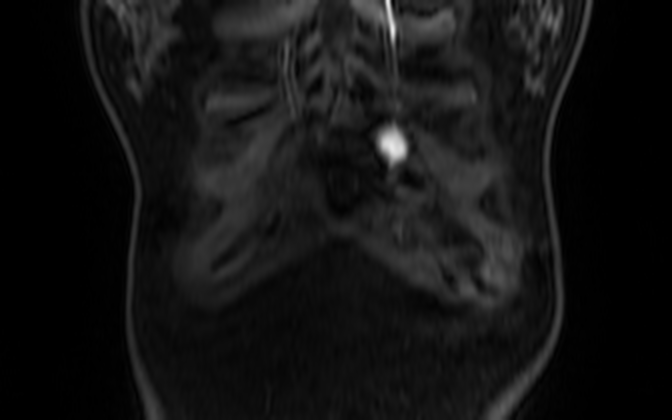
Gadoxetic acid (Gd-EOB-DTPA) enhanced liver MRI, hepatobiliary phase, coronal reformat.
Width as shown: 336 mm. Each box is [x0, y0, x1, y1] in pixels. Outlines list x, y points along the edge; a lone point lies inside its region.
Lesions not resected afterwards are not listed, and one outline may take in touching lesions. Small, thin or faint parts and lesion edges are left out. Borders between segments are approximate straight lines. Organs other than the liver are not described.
Segment 3 lies at outline 385,132 396,132 399,136 404,132 409,137 407,141 407,150 409,154 404,159 386,158 386,153 380,146 380,141.
This slice passes through no resected lesion.